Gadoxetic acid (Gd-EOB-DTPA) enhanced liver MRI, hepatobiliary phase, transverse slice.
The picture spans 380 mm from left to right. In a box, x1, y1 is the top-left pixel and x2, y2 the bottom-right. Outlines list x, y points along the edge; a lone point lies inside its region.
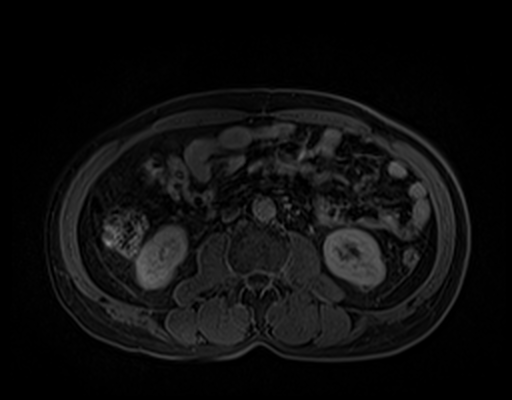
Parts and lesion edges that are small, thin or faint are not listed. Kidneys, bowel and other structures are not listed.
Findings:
- Right paraspinal muscle group: outline 214,298 225,300 226,312 232,306 247,308 247,333 243,339 229,345 215,341 208,343 198,329 197,343 184,343 168,331 166,314 176,308 193,308 197,316 200,308
- Left paraspinal muscle group: outline 282,298 286,306 290,298 303,298 306,304 317,306 318,314 324,304 335,306 347,316 349,331 343,339 329,343 318,343 319,333 305,343 282,343 270,331 268,319 270,306